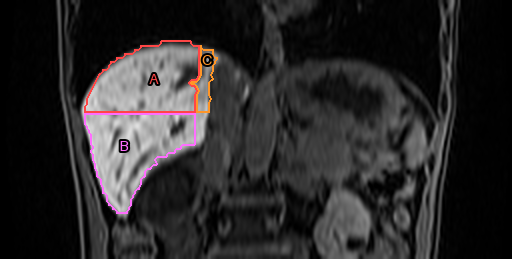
Gd-EOB-DTPA MRI, hepatobiliary phase, before liver resection, coronal reformat, with regions outlined and lettered.
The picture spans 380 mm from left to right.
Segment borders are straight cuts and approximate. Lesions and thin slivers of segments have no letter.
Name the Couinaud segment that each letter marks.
A: Couinaud segment VIII
B: Couinaud segment V
C: Couinaud segment VII